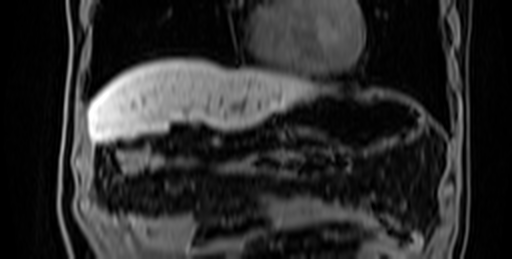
Liver MRI in the hepatobiliary phase after gadoxetic acid, coronal reformatted image.
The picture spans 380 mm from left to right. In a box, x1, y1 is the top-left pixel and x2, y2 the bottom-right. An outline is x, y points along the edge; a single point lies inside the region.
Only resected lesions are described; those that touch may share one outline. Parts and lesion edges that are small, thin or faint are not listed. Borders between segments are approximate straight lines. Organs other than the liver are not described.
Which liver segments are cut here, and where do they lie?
Segment II (left lateral section, superior) occupies x1=202 y1=65 x2=331 y2=109. Segment III (left lateral section, inferior) lies at x1=200 y1=109 x2=277 y2=128. Segment IV (left medial section) is seen at x1=88 y1=57 x2=211 y2=141.